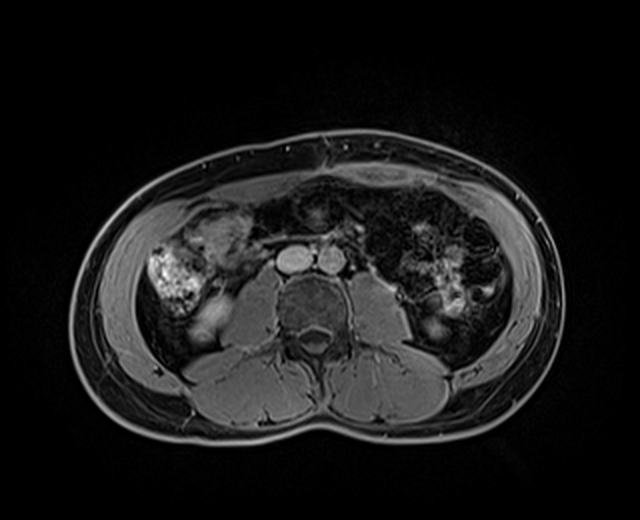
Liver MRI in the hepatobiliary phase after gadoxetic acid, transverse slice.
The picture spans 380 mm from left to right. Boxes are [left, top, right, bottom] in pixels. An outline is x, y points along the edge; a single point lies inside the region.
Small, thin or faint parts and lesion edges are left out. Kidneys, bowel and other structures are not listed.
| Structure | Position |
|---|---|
| right paraspinal muscle group (erector spinae) | [194, 364, 311, 425] |
| left paraspinal muscle group (erector spinae) | [332, 360, 447, 421] |